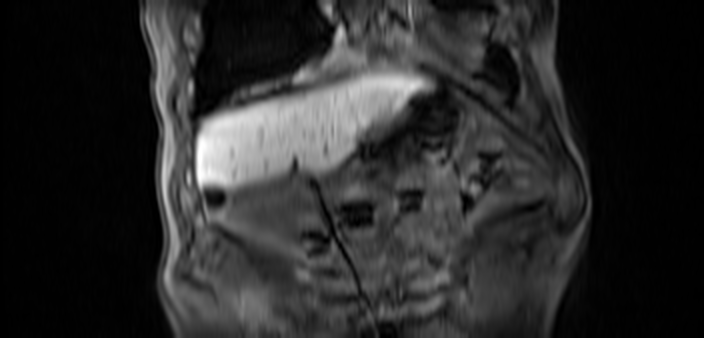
Gadoxetic acid (Gd-EOB-DTPA) enhanced liver MRI, hepatobiliary phase, coronal reconstruction from the axial series.
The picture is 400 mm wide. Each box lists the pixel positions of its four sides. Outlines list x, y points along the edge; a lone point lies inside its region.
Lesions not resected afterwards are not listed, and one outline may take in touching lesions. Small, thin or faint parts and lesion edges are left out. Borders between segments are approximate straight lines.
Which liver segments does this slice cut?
Segments II, III and IV.
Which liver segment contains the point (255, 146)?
Segment IV.
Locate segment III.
Outline (295, 132) (361, 132) (361, 135) (349, 157) (345, 157) (338, 168) (333, 168) (330, 173) (319, 173) (316, 178) (314, 173) (305, 173) (294, 157).